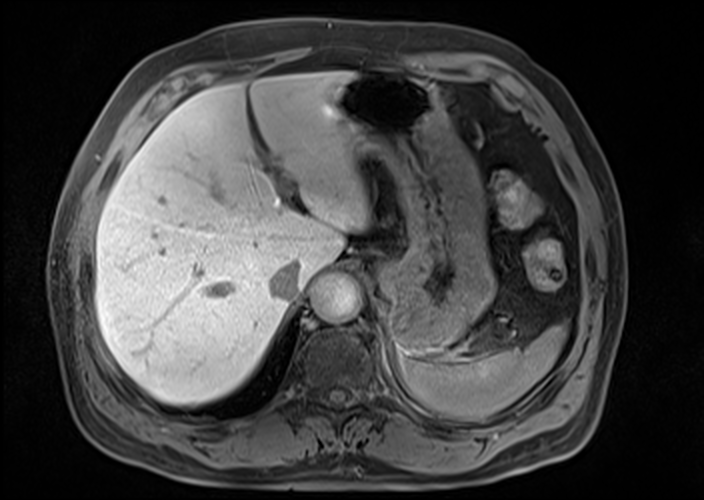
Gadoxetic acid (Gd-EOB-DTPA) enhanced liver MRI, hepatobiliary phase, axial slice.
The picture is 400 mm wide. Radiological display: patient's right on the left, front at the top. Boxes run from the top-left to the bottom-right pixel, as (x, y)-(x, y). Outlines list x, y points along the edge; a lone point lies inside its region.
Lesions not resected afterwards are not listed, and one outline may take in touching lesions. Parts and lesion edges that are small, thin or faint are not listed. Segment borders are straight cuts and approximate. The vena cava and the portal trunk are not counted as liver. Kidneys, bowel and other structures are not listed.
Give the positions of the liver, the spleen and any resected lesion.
The liver is seen at (96, 72)-(365, 403). The spleen occupies outline (552, 328) (563, 330) (563, 337) (549, 367) (523, 393) (499, 407) (483, 413) (450, 413) (430, 405) (410, 385) (412, 362) (444, 370) (475, 368) (496, 354) (525, 350).